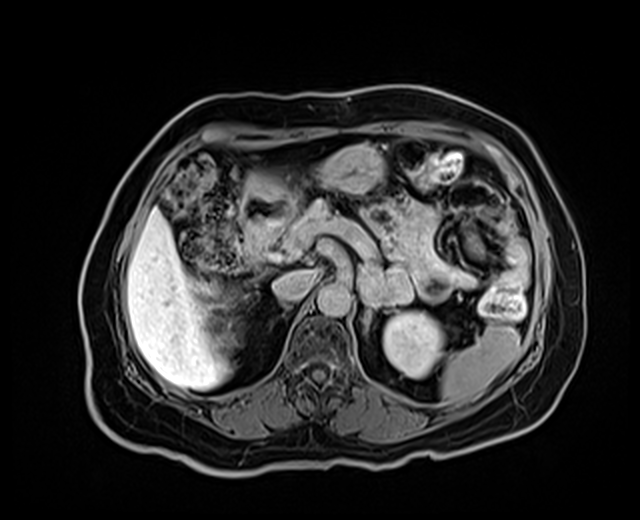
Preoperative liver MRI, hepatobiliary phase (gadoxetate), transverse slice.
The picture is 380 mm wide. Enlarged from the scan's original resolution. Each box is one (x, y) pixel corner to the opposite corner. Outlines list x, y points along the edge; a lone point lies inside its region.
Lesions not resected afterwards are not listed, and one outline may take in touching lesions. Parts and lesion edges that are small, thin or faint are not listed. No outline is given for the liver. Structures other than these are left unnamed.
The spleen lies at outline 496,326 509,326 513,330 517,336 515,353 479,391 448,399 444,391 446,366 462,352 479,344 486,332. The right paraspinal muscle group occupies outline 270,382 285,386 284,404 311,400 313,411 305,415 298,413 299,421 287,427 268,427 265,435 242,435 233,429 222,429 210,419 214,412 234,406 249,406. The left paraspinal muscle group is seen at outline 352,388 371,390 379,398 382,408 401,406 410,414 419,414 427,423 397,439 362,439 359,431 342,435 330,427 336,412 328,409 328,404 332,400 353,404.